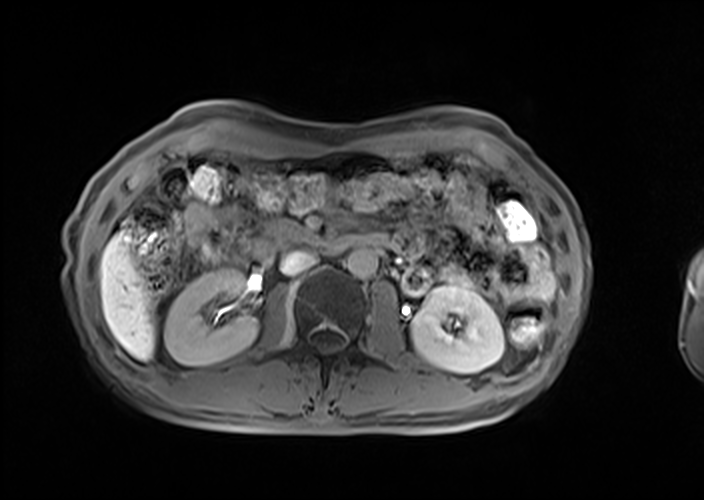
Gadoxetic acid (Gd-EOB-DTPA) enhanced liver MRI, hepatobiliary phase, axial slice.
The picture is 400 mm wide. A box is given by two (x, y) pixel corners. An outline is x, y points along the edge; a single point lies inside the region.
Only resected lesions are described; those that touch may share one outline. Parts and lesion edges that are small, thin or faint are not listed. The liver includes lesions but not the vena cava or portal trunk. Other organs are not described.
The liver is seen at outline (118, 232) (121, 232) (123, 251) (131, 267) (145, 280) (145, 289) (151, 298) (151, 321) (155, 328) (151, 361) (140, 361) (128, 353) (104, 317) (100, 262) (102, 252). The right paraspinal muscle group lies at outline (260, 362) (285, 362) (300, 370) (309, 368) (317, 380) (317, 401) (299, 415) (234, 413) (192, 405) (176, 391) (178, 382) (188, 376) (229, 372). The left paraspinal muscle group is seen at outline (370, 364) (387, 366) (418, 378) (447, 378) (463, 384) (467, 395) (461, 403) (415, 415) (383, 411) (340, 415) (330, 401) (332, 378) (340, 372) (351, 374) (356, 368).
No resected lesion lies on this slice.